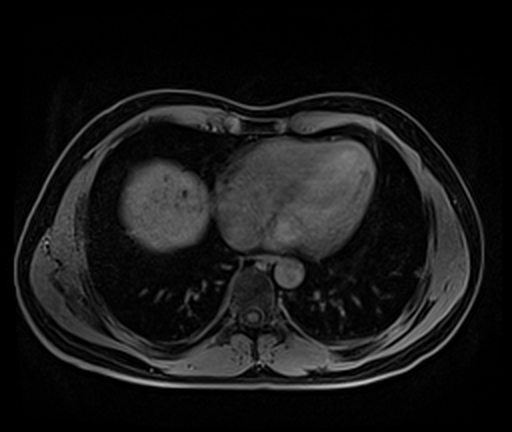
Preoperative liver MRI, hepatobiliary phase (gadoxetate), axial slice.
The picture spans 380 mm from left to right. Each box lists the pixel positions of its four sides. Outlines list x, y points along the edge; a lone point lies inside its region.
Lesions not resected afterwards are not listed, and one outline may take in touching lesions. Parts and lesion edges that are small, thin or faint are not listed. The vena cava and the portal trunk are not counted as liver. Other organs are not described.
Liver: left=122, top=160, right=203, bottom=251.
No lesion that was later resected is cut by this slice.